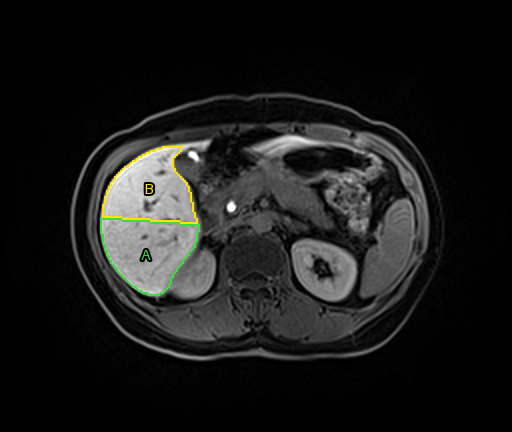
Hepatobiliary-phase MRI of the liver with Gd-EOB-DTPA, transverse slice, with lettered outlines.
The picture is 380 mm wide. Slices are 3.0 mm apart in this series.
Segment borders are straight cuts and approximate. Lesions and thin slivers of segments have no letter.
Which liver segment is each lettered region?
A: segment VI (right posterior section, inferior)
B: segment V (right anterior section, inferior)